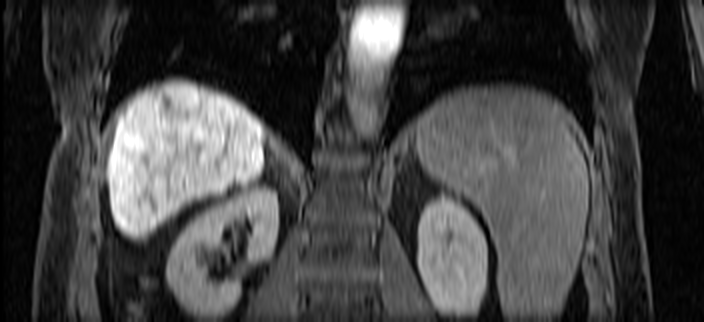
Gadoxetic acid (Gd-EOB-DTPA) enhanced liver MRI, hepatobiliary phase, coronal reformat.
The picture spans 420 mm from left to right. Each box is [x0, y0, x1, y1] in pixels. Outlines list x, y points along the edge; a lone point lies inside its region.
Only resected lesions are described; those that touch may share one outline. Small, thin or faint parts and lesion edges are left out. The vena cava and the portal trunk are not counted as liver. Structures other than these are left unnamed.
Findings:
- Liver: outline 166,81 207,86 217,96 239,101 249,116 256,116 265,137 261,142 263,169 256,180 235,180 224,190 211,190 208,195 187,200 175,215 167,215 147,235 124,235 112,215 106,179 116,122 136,96 160,91
- Spleen: outline 460,91 537,91 557,106 575,142 583,167 583,220 579,222 573,260 559,288 563,295 547,321 504,321 500,252 488,217 464,190 437,180 418,154 418,122 438,101 458,96
- Liver lesion: outline 166,81 193,81 199,104 188,105 182,115 169,115 160,104; longest diameter 25 mm here